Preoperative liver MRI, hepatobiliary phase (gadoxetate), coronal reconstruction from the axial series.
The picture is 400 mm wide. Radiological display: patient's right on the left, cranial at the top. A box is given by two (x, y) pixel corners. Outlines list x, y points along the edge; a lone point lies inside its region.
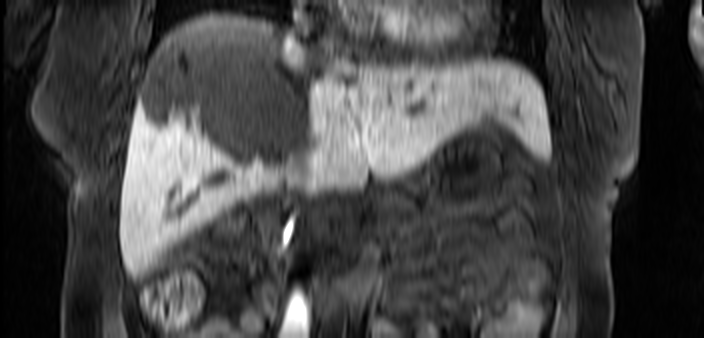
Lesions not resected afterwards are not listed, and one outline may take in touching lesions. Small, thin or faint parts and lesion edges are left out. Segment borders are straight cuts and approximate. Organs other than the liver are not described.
Located structures:
- Segment I (caudate lobe): outline (319, 79) (343, 80) (339, 88) (359, 128) (367, 178) (353, 194) (310, 194) (304, 183) (310, 172) (308, 154) (314, 146) (310, 135) (314, 130) (310, 107) (326, 88) (325, 84) (318, 83)
- Segment II (left lateral section, superior): outline (483, 58) (520, 63) (537, 80) (547, 101) (551, 142) (523, 142) (516, 128) (496, 115) (481, 115) (474, 126) (455, 131) (446, 142) (364, 142) (346, 98) (349, 69) (450, 69) (453, 63) (480, 63)
- Segment III (left lateral section, inferior): outline (364, 143) (443, 143) (443, 146) (435, 147) (424, 163) (419, 163) (408, 173) (401, 173) (398, 179) (379, 179) (368, 168) and outline (524, 143) (551, 143) (551, 157) (536, 157) (532, 149) (525, 147)
- Segment V (right anterior section, inferior): outline (277, 158) (283, 159) (283, 172) (279, 175) (279, 178) (275, 180) (275, 188) (255, 189) (253, 194) (251, 194) (248, 199) (248, 186) (246, 180) (256, 180) (259, 174) (262, 174) (265, 169) (268, 169) (271, 164) (276, 162)
- Segment VI (right posterior section, inferior): outline (127, 142) (264, 142) (273, 153) (289, 153) (289, 157) (284, 163) (277, 157) (256, 179) (246, 179) (246, 200) (235, 200) (212, 221) (195, 226) (162, 258) (143, 268) (140, 279) (133, 279) (120, 246) (120, 191)
- Segment VII (right posterior section, superior): outline (195, 16) (239, 16) (247, 27) (245, 35) (264, 42) (273, 54) (279, 72) (273, 75) (262, 142) (128, 141) (136, 96) (144, 83) (148, 64) (172, 33)
- Segment VIII (right anterior section, superior): outline (240, 16) (274, 21) (281, 37) (294, 37) (297, 46) (303, 48) (297, 61) (301, 83) (307, 91) (307, 105) (296, 142) (264, 141) (264, 122) (270, 109) (274, 75) (280, 70) (266, 43) (256, 36) (246, 35) (248, 27)
- Liver lesion: (138, 16)-(307, 168); lying in segment VII, extending into segment VIII; measuring 98 mm on this slice; hypointense relative to the liver